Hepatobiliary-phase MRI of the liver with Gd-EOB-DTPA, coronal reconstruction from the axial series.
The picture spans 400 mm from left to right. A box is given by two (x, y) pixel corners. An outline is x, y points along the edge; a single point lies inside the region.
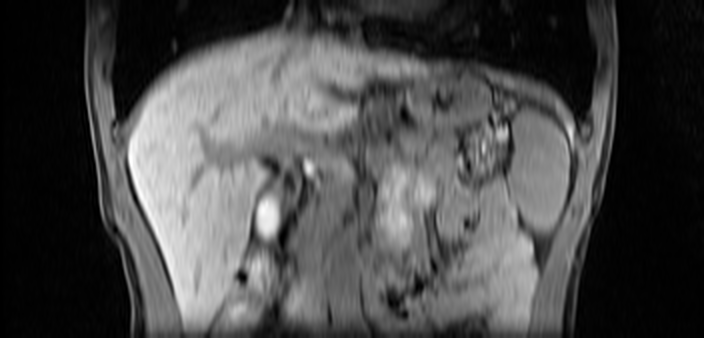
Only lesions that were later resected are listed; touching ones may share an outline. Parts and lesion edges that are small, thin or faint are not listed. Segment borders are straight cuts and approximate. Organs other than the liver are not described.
Segment I is seen at (322, 115). Segment II: (349, 66). Segment IV is seen at (292, 78). Segment V is seen at (197, 196). Segment VIII: (227, 94).
This slice passes through no resected lesion.